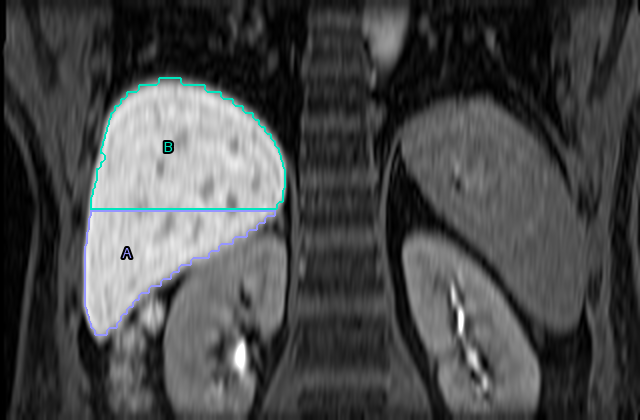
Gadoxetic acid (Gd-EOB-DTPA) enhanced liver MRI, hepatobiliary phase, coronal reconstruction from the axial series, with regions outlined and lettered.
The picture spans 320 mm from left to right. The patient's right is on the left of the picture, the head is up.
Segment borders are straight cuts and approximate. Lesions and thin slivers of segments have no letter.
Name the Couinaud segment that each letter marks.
A: segment VI (right posterior section, inferior)
B: segment VII (right posterior section, superior)